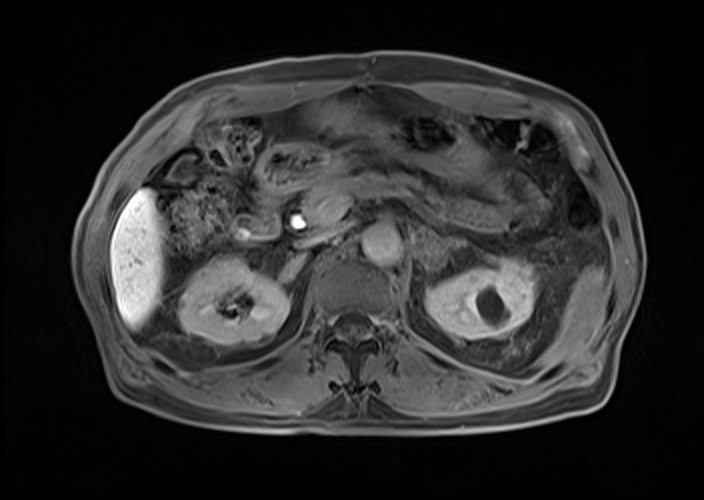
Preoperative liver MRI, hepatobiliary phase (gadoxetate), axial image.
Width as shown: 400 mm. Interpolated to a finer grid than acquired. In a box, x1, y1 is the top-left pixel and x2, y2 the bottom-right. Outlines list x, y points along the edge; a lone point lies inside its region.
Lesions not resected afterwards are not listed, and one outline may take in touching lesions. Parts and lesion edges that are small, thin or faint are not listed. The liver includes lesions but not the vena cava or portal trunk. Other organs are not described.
The liver occupies outline 142,188 151,188 157,210 163,256 161,285 159,303 151,317 135,327 128,327 122,321 116,303 110,246 122,210 132,194. The spleen is seen at outline 586,272 595,272 595,275 599,276 601,295 599,296 599,303 595,304 593,317 591,321 587,322 587,327 583,330 583,333 570,337 568,304 572,292 576,291 578,280 583,278. The right paraspinal muscle group occupies outline 298,354 309,356 310,376 316,364 326,365 330,354 339,356 347,379 341,387 335,381 329,384 331,397 327,401 303,411 280,413 226,409 198,395 202,386 275,374 288,358. The left paraspinal muscle group is seen at outline 400,352 450,380 479,382 487,393 451,413 410,413 390,405 380,397 380,386 375,381 366,385 362,374 368,358 375,356 395,378.
No resected lesion lies on this slice.